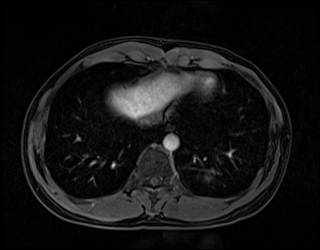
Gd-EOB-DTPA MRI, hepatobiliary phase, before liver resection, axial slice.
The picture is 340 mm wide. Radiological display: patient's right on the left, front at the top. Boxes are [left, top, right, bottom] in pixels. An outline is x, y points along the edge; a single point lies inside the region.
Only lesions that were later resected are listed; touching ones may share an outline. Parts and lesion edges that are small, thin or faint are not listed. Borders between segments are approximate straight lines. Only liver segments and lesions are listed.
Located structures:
- Segment 2: (166, 87)
- Segment 4: (142, 97)
- Segment 8: (117, 101)
No resected lesion lies on this slice.